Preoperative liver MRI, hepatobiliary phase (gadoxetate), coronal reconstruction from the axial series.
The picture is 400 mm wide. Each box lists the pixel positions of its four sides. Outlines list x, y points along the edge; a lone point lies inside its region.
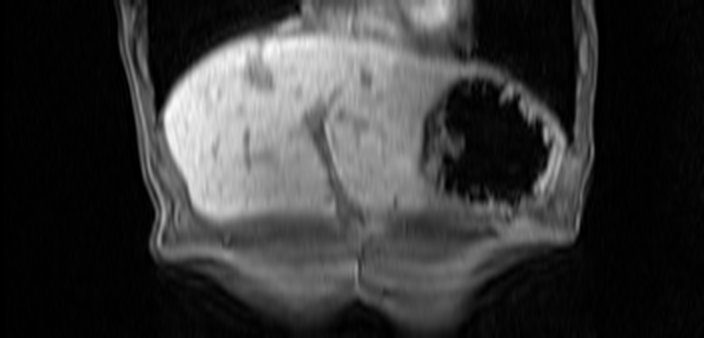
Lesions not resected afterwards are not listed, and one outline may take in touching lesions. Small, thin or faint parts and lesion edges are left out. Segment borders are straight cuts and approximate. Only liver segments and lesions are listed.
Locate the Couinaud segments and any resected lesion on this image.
Couinaud segment II: outline (352, 42) (362, 42) (365, 48) (403, 48) (409, 58) (418, 58) (429, 69) (442, 69) (447, 77) (441, 85) (441, 93) (434, 100) (330, 99) (338, 75) (350, 67). Couinaud segment III occupies outline (327, 100) (432, 100) (421, 128) (421, 172) (433, 194) (427, 194) (418, 205) (363, 205) (360, 200) (353, 200) (338, 183) (338, 175) (326, 172) (324, 154) (315, 152) (310, 146) (312, 122). Couinaud segment IV: outline (307, 32) (351, 38) (349, 67) (311, 122) (309, 146) (323, 154) (329, 194) (318, 210) (233, 216) (232, 186) (246, 149) (228, 126) (212, 125) (224, 85) (248, 72) (256, 37). Couinaud segment V lies at outline (165, 132) (234, 132) (241, 138) (245, 151) (237, 183) (231, 186) (231, 215) (226, 221) (207, 221) (196, 209) (182, 170) (174, 162). Couinaud segment VIII lies at outline (239, 37) (255, 37) (255, 51) (247, 72) (223, 85) (223, 104) (217, 107) (217, 120) (211, 122) (213, 127) (228, 127) (229, 131) (166, 131) (160, 117) (172, 85) (207, 53) (216, 53). The hepatic lesion lies at outline (251, 69) (270, 69) (271, 70) (275, 80) (275, 83) (273, 85) (273, 88) (269, 91) (268, 94) (255, 94) (254, 93) (254, 85) (252, 83) (250, 83) (250, 80) (248, 77), in Couinaud segment IV, measuring 17 mm on this slice, hypointense to the surrounding liver.